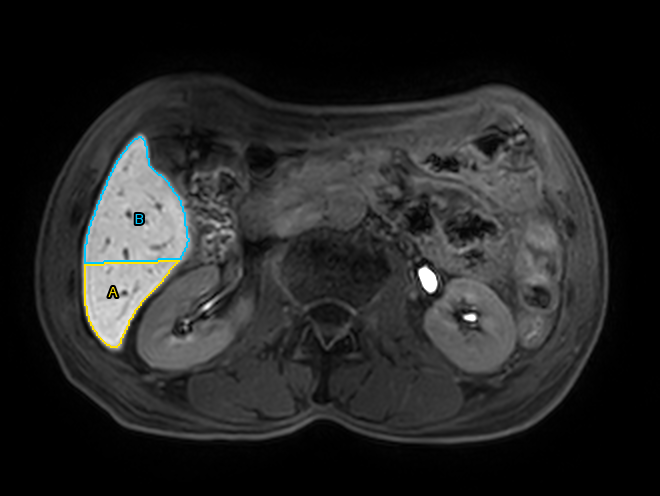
Gd-EOB-DTPA MRI, hepatobiliary phase, before liver resection, transverse slice, with regions outlined and lettered.
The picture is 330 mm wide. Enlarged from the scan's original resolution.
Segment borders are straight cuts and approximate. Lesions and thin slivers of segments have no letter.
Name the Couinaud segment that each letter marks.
A: segment VI
B: segment V